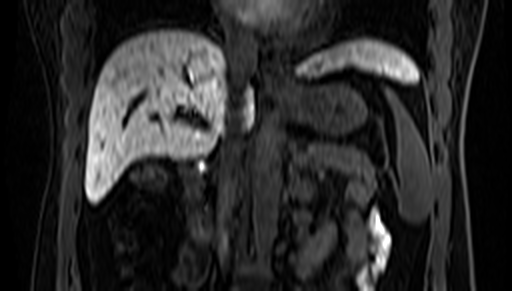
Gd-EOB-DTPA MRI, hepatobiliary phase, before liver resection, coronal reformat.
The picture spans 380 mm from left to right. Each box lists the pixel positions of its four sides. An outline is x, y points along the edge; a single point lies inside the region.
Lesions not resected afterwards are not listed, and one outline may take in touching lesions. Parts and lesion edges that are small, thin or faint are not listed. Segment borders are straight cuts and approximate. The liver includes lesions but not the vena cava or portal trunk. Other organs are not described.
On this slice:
- Liver: box left=86, top=28, right=225, bottom=201 and box left=240, top=86, right=255, bottom=128 and outline (347, 40) (378, 40) (380, 44) (399, 49) (411, 61) (417, 79) (409, 84) (406, 80) (397, 80) (389, 72) (363, 68) (361, 64) (342, 64) (340, 68) (318, 72) (316, 76) (300, 75) (298, 65) (318, 53) (336, 49)
- Spleen: left=396, top=105, right=429, bottom=221
No lesion that was later resected is cut by this slice.